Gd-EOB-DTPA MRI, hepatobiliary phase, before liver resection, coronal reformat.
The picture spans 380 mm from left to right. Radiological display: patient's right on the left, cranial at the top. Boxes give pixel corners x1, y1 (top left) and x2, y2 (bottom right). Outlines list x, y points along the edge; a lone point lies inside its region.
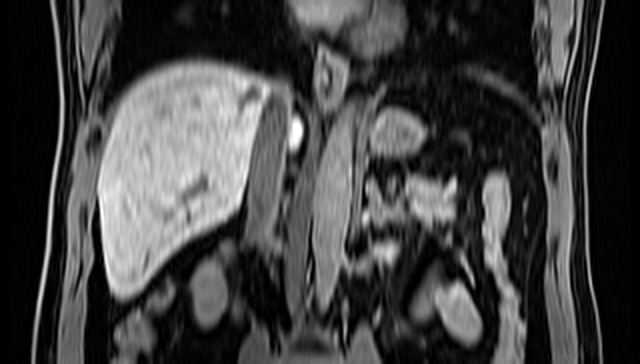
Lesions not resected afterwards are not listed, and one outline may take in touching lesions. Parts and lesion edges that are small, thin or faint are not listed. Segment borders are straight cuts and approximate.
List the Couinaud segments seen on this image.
Couinaud segments I, V, VII and VIII.
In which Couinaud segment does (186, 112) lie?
Couinaud segment VIII.
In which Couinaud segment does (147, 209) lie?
Couinaud segment V.